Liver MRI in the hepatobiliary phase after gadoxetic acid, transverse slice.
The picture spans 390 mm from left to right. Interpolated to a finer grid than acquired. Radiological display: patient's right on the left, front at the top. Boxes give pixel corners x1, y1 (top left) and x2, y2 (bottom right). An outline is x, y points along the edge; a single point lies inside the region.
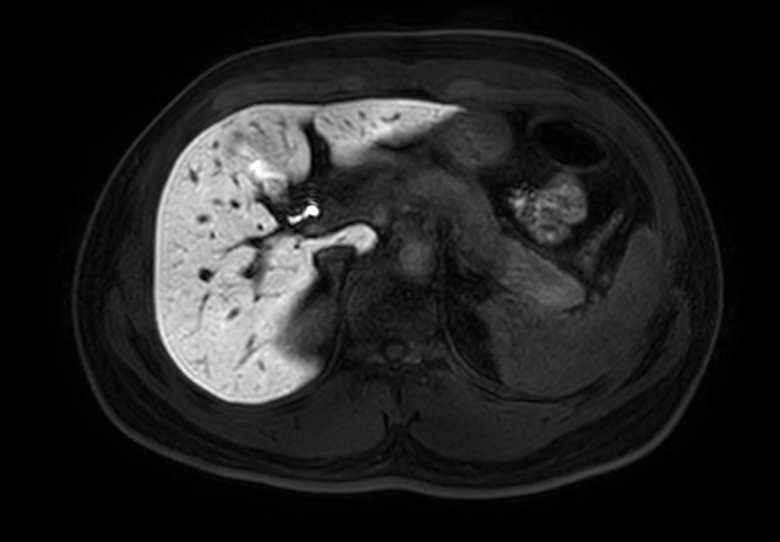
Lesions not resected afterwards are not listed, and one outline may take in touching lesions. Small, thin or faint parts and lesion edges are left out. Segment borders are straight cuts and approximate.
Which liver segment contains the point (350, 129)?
S3.
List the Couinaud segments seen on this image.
S1, S3, S4, S5 and S6.
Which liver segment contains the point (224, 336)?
S6.
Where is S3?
Outline 360,98 419,98 455,104 459,109 419,137 374,143 363,161 344,165 328,155 326,142 316,131 314,116 324,106.
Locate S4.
Outline 288,104 317,110 313,121 297,122 309,148 309,167 301,179 288,181 284,177 276,156 259,135 240,135 233,142 231,159 198,139 206,135 208,126 234,112.
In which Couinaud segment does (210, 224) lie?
S5.